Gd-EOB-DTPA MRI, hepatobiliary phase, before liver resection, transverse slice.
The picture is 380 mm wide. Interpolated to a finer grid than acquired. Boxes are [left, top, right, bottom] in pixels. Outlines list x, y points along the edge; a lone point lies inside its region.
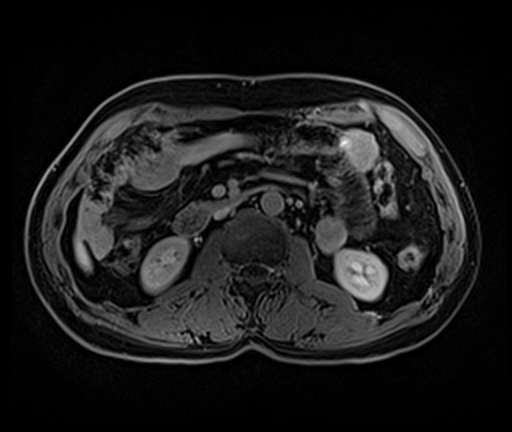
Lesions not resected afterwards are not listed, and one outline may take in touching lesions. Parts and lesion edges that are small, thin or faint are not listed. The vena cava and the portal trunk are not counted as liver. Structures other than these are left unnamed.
The liver is seen at (82, 257). The right paraspinal musculature lies at outline 212,290 223,292 230,298 241,298 243,302 245,315 231,339 212,339 209,331 202,337 186,329 183,332 185,341 172,341 156,339 142,331 140,316 148,308 176,300 197,300. The left paraspinal musculature is seen at outline 282,292 297,292 302,300 315,300 318,308 337,308 358,316 369,316 373,327 359,339 346,339 331,345 298,345 291,339 266,337 264,324 258,317 258,304 260,300 275,298.
No resected lesion lies on this slice.